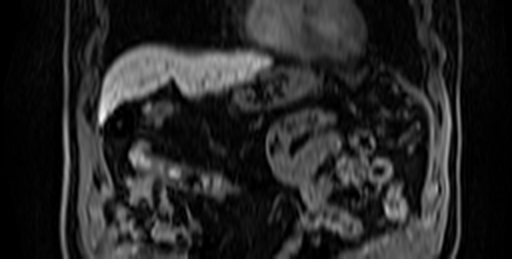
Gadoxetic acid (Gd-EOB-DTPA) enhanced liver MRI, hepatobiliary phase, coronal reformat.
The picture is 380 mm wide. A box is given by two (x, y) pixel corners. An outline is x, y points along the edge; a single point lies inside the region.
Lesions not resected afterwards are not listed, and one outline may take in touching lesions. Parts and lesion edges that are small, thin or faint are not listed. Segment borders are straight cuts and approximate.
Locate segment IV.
Outline (140, 45) (165, 45) (167, 49) (195, 55) (177, 80) (161, 84) (146, 96) (119, 100) (105, 116) (100, 116) (102, 86) (108, 69) (118, 57).
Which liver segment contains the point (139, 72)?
Segment IV.
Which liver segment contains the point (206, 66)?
Segment II.
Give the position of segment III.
Outline (176, 81) (239, 81) (239, 83) (229, 84) (226, 88) (217, 88) (214, 92) (201, 92) (198, 96) (187, 96).
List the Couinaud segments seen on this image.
Segments II, III and IV.